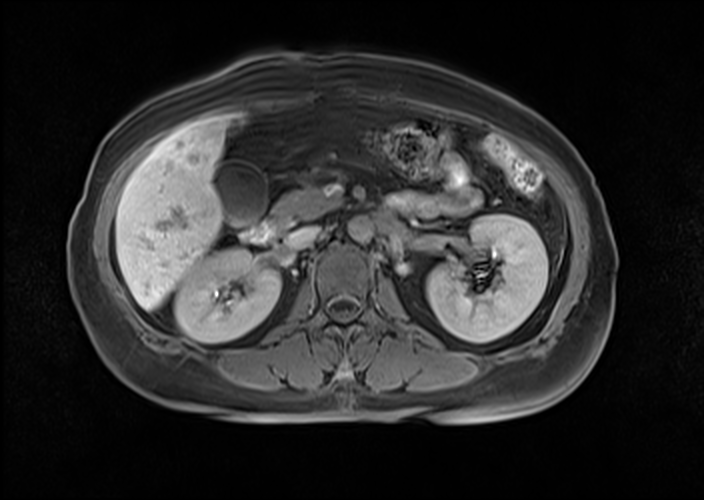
Gadoxetic acid (Gd-EOB-DTPA) enhanced liver MRI, hepatobiliary phase, axial slice.
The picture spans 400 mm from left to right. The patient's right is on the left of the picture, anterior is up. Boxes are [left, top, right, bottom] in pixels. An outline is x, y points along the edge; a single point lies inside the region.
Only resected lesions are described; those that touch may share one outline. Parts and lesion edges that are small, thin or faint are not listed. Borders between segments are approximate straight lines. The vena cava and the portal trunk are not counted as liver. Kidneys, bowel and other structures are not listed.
Located structures:
- Liver: [116, 110, 247, 309]
- Right paraspinal muscle group: [218, 334, 335, 389]
- Left paraspinal muscle group: [350, 338, 473, 391]